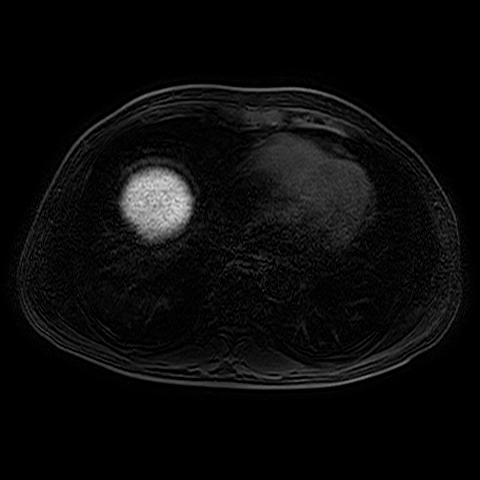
Gd-EOB-DTPA MRI, hepatobiliary phase, before liver resection: 8 axial slices through the liver, ordered from head to feet.
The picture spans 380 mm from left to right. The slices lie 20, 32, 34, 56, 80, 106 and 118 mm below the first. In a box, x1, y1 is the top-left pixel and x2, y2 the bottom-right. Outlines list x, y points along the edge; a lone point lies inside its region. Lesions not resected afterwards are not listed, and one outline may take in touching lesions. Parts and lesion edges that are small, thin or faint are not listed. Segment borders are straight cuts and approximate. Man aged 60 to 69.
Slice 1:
Seen here: segments IV and VIII.
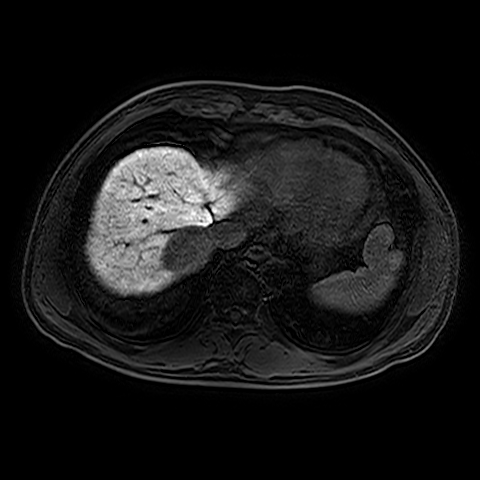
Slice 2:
Seen here: segments II, IV, VII and VIII. Lesion at x1=160 y1=229 x2=209 y2=274, located in segment VII, measuring 43 mm on this slice, darker than the surrounding parenchyma.
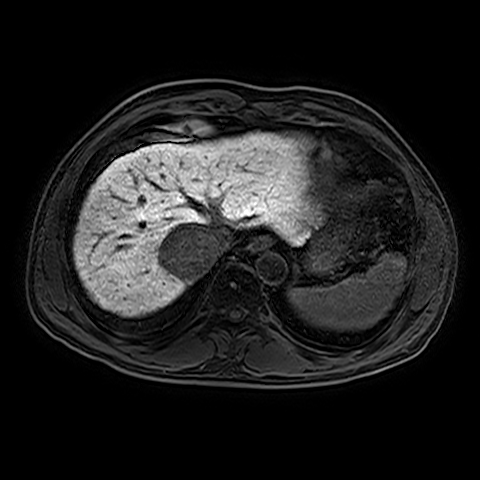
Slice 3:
Seen here: segments II, IV, VII and VIII. Lesion at x1=159 y1=224 x2=224 y2=280, in segment VII, extending into segment VIII, 55 mm across on this slice, darker than the surrounding parenchyma.
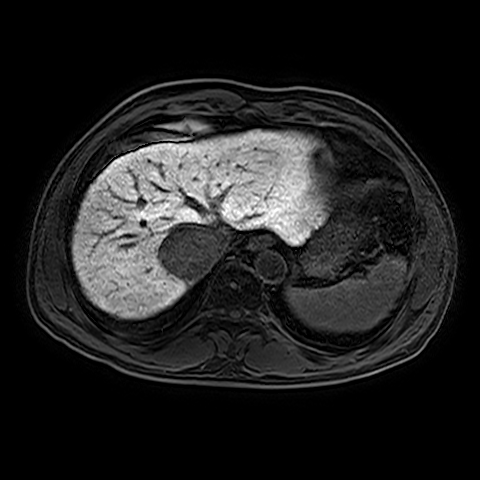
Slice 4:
Seen here: segments II, IV, VII and VIII. Lesion at x1=158 y1=224 x2=226 y2=280, located in segment VII, extending into segment VIII, measuring 57 mm on this slice, darker than the surrounding parenchyma.
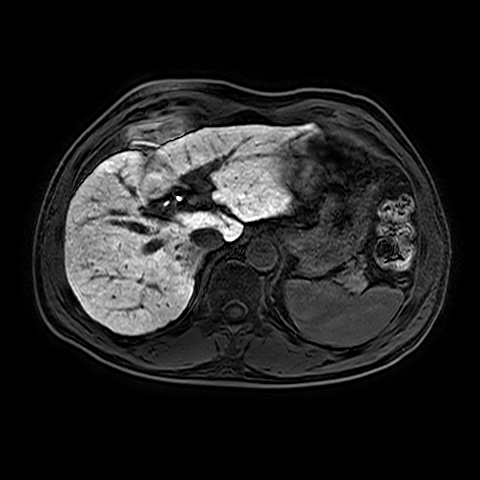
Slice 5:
Seen here: segments I, III, IV, V and VI. Lesion at x1=174 y1=243 x2=202 y2=270, lying in segment VI, longest diameter 25 mm here, hypointense to the surrounding liver.
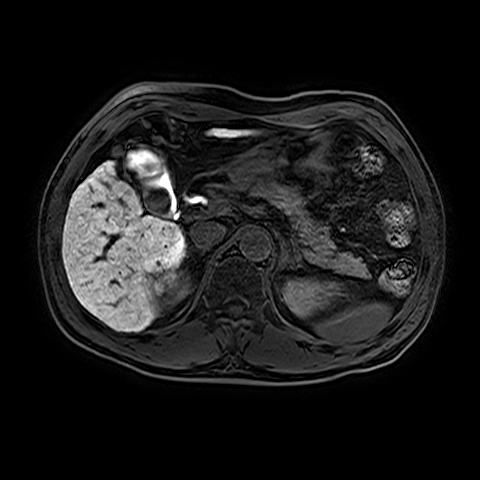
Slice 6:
Seen here: segments III, V and VI.
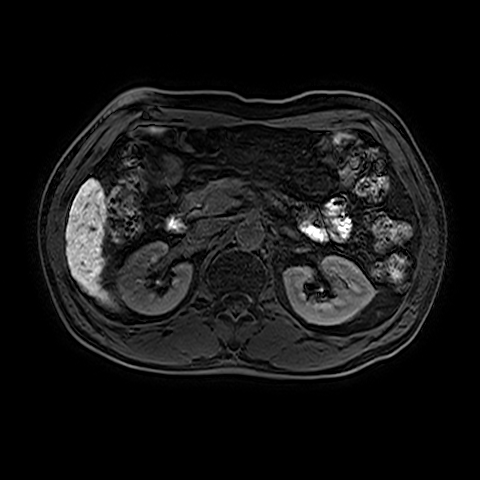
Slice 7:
Seen here: the liver.
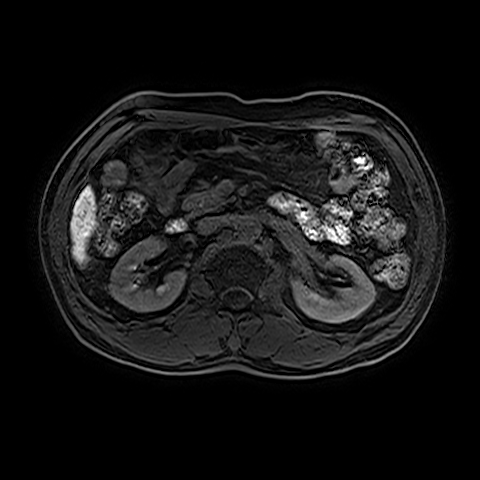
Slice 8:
Seen here: the liver.
Impression: lesion in segment VII, up to 57 mm across; later resected. Pathology after resection: hepatocellular carcinoma. Non-tumoral liver on pathology: hepatitis.